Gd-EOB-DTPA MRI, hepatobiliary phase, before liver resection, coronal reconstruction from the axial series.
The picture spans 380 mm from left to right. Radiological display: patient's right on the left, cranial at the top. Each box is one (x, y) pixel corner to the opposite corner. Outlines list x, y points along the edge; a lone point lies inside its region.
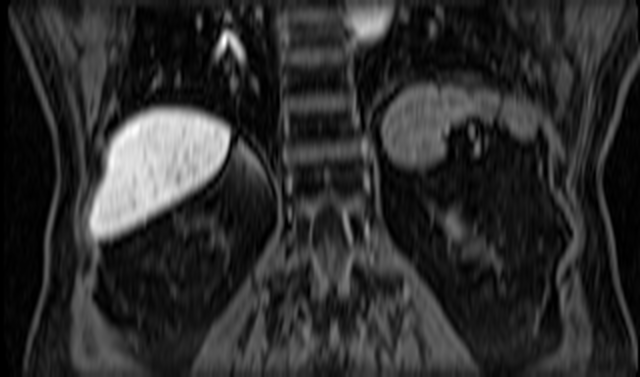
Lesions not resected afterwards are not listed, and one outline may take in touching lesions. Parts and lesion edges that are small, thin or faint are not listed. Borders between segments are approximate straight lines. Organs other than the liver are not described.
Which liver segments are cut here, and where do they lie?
S6 lies at (137, 185). S7 lies at (160, 129).
No lesion that was later resected is cut by this slice.